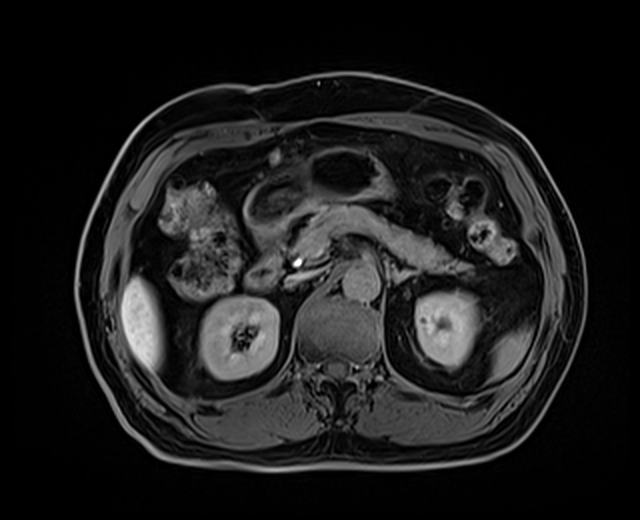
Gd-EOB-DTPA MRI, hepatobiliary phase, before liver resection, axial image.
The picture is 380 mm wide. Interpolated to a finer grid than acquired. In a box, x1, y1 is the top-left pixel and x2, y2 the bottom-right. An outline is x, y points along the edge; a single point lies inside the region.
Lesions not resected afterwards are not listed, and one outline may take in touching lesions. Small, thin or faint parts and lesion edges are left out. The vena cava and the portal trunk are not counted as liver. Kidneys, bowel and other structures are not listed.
The liver occupies outline 132,280 139,280 145,286 157,316 159,359 151,367 136,357 124,331 122,300. The spleen is seen at outline 524,328 531,330 529,345 525,348 521,359 503,377 496,381 494,379 494,368 492,367 494,365 494,352 498,351 498,346 504,341 504,338 509,338. The right paraspinal musculature occupies outline 294,392 303,394 310,408 320,398 329,400 333,406 333,411 321,418 323,427 303,441 284,437 281,443 248,445 222,439 198,427 194,421 196,416 229,416 252,406 273,404. The left paraspinal musculature occupies outline 380,388 387,390 396,400 411,400 454,412 475,414 479,419 463,433 433,441 368,435 356,429 358,414 350,413 346,404 357,394 373,408 376,404 372,401 372,394.
No lesion that was later resected is cut by this slice.